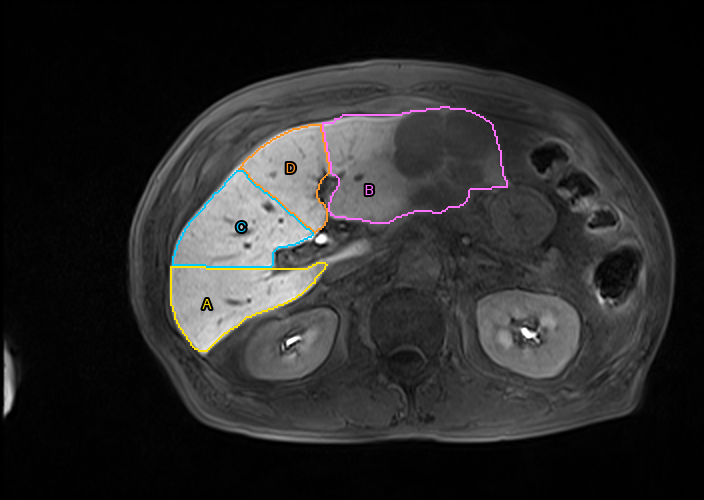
Gd-EOB-DTPA MRI, hepatobiliary phase, before liver resection, transverse slice, with regions outlined and lettered.
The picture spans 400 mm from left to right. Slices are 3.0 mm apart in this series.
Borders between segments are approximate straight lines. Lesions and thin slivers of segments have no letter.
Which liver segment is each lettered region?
A: segment 6
B: segment 3
C: segment 5
D: segment 4